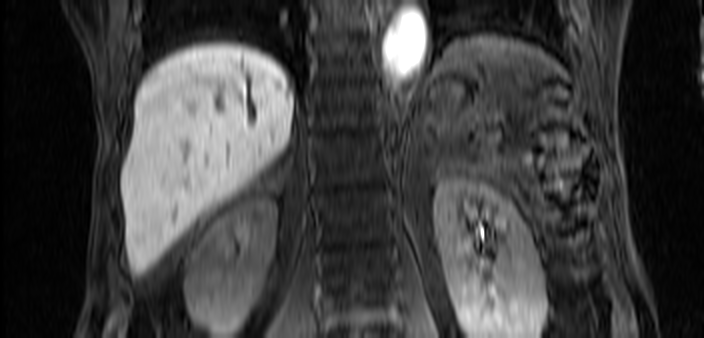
Gd-EOB-DTPA MRI, hepatobiliary phase, before liver resection, coronal reformatted image.
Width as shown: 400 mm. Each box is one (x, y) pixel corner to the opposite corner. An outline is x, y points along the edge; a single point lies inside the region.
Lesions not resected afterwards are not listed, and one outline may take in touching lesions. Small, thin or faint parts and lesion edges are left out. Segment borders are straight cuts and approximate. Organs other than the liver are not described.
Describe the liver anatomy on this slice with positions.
Segment VI occupies outline 133,132 291,132 291,135 274,163 269,163 228,200 209,205 150,268 145,268 142,274 133,274 126,252 126,212 120,188 122,165 128,157. Segment VII is seen at outline 195,42 244,42 247,48 261,48 269,58 276,58 287,80 287,88 293,91 293,130 136,131 132,112 136,109 140,80 149,69 156,67 159,58 168,58 180,48 192,48.
No resected lesion lies on this slice.